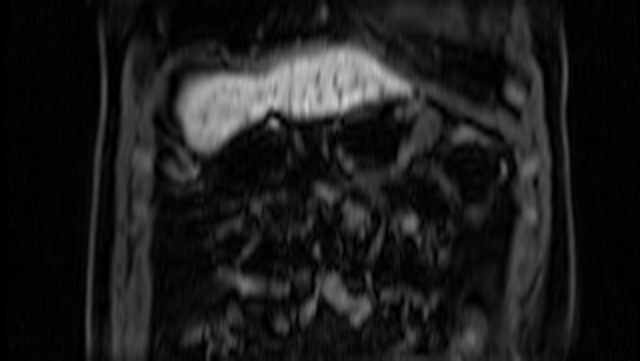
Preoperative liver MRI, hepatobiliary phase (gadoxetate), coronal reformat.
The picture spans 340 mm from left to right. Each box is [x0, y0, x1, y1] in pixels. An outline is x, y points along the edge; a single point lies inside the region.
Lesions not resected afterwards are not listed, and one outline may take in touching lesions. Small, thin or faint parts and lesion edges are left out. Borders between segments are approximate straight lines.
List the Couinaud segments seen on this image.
S2 and S4.
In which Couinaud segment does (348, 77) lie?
S2.